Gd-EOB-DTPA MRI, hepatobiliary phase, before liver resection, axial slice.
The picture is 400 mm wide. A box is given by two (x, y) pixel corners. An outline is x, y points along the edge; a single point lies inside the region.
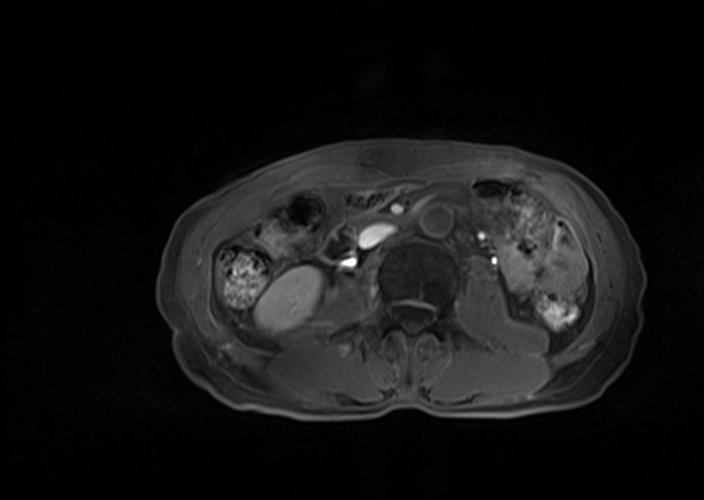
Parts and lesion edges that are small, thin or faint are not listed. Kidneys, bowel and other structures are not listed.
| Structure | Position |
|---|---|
| right paraspinal musculature | (317, 371) |
| left paraspinal musculature | (424, 352)-(547, 401) |